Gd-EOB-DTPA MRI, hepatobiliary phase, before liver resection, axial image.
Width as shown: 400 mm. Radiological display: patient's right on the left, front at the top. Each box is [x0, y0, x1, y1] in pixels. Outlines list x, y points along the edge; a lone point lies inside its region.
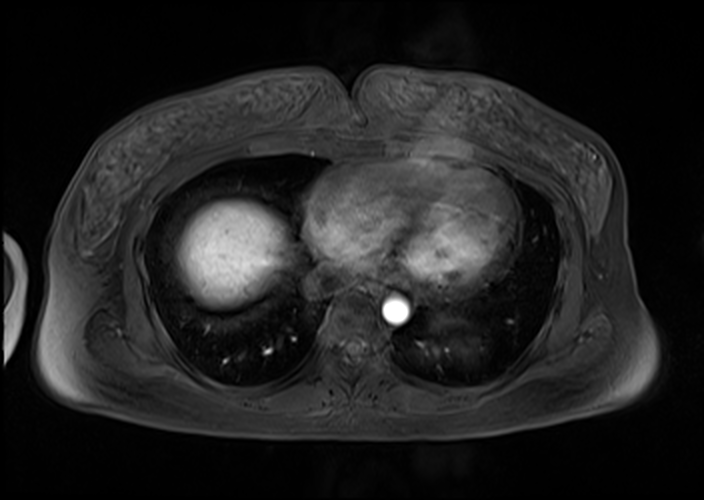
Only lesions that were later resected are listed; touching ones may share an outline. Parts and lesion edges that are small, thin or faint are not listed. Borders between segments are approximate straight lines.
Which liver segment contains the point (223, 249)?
Segment VIII.
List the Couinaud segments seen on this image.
Segments IV, VII and VIII.
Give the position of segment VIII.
Outline 224,200 237,200 281,238 283,269 265,293 188,293 180,283 176,244 182,228 198,210.